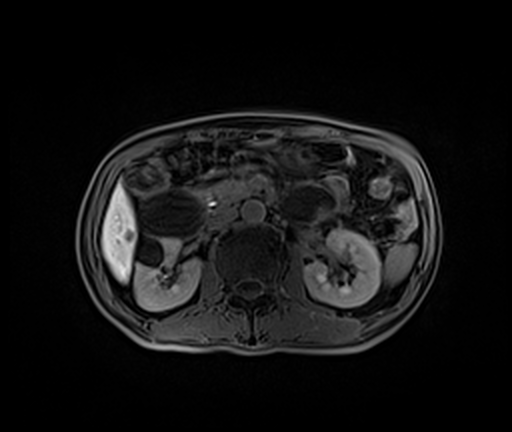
Gd-EOB-DTPA MRI, hepatobiliary phase, before liver resection, axial image.
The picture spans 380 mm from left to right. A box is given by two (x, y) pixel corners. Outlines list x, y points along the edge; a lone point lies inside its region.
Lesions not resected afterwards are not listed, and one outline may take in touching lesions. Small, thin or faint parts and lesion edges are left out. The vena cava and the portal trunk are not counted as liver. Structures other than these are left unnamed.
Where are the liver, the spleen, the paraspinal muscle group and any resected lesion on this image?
Liver: (102, 182)-(135, 283). The spleen occupies (386, 244)-(415, 281). The right paraspinal muscle group lies at (156, 292)-(249, 341). The left paraspinal muscle group occupies (260, 300)-(363, 341).